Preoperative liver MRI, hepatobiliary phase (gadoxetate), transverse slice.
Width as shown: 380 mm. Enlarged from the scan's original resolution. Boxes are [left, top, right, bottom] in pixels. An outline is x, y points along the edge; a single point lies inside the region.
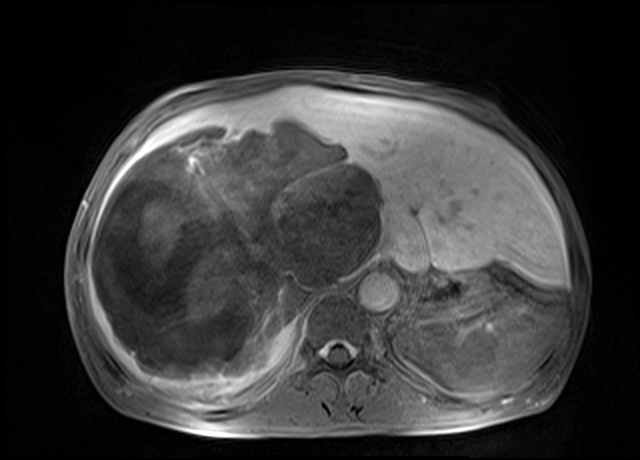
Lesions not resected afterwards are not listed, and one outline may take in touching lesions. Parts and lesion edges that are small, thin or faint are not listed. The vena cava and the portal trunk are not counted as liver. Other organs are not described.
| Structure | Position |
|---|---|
| liver | [86, 84, 569, 393] |
| spleen | [398, 304, 567, 389] |
| focal liver lesion | [90, 118, 383, 389]; 185 mm across on this slice; hypointense to the surrounding liver |